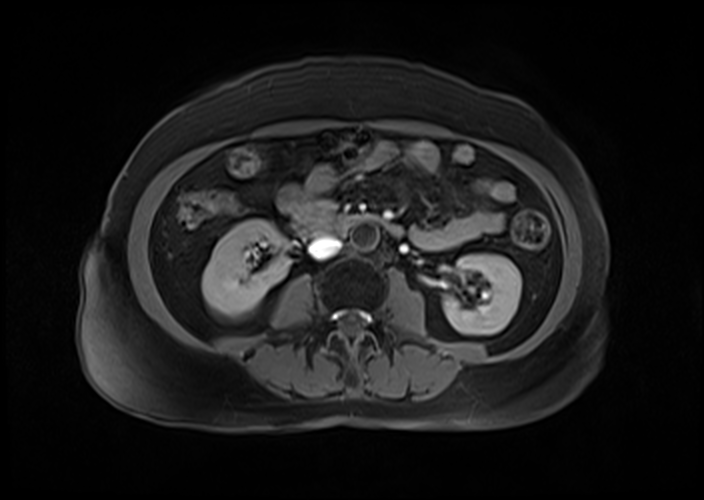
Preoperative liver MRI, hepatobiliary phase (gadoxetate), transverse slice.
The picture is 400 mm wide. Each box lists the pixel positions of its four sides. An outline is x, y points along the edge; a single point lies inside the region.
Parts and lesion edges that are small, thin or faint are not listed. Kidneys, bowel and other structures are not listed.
{"right paraspinal muscle group": "outline (264, 344) (274, 348) (293, 344) (296, 350) (305, 346) (305, 363) (310, 368) (314, 367) (314, 356) (323, 352) (339, 364) (335, 377) (341, 385) (325, 395) (308, 395) (262, 377) (252, 360)", "left paraspinal muscle group": "outline (406, 346) (439, 352) (444, 358) (457, 362) (455, 375) (437, 395) (418, 399) (413, 389) (403, 395) (386, 395) (370, 385) (370, 362) (385, 350) (387, 365) (391, 366) (394, 352)"}